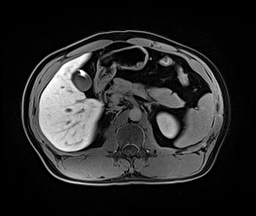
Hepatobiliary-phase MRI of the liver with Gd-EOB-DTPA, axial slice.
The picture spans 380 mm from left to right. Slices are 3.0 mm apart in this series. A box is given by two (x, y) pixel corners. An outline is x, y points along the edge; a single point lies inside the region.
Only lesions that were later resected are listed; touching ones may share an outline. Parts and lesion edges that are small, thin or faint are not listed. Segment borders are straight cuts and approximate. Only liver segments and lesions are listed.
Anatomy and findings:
- Segment IV: (73, 65)
- Segment V: (60, 94)
- Segment VI: (67, 130)
This slice passes through no resected lesion.